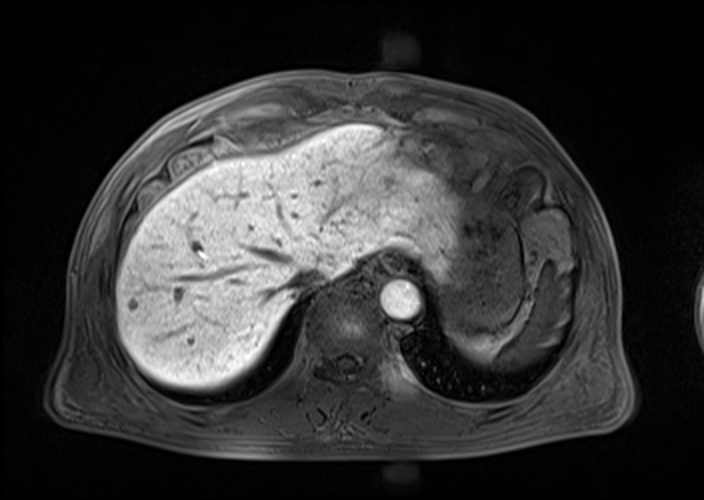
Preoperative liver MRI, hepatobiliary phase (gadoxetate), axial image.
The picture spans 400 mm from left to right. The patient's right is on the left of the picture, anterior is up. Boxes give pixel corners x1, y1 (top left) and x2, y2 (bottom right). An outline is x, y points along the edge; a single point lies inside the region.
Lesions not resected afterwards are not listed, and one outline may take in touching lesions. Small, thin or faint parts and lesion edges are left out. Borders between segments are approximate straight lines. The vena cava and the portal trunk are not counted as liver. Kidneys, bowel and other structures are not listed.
The liver occupies x1=116 y1=124 x2=457 y2=387. Spleen: outline 546,268 551,270 551,301 543,322 543,333 537,336 523,359 504,361 502,356 522,335 528,318 538,307.